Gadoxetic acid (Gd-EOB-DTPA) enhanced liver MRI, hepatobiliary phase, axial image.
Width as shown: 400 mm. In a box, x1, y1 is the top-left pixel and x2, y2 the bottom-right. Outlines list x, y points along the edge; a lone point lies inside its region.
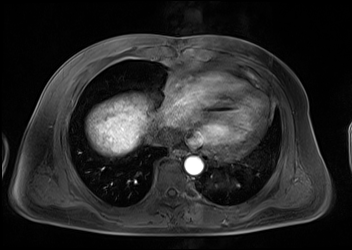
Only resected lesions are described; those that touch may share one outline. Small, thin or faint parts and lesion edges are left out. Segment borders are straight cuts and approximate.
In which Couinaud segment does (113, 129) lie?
S8.
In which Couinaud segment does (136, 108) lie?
S4.
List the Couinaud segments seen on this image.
S4, S7 and S8.